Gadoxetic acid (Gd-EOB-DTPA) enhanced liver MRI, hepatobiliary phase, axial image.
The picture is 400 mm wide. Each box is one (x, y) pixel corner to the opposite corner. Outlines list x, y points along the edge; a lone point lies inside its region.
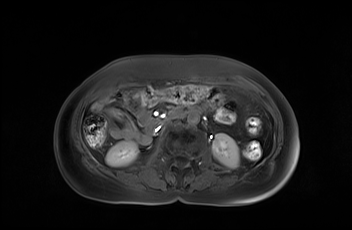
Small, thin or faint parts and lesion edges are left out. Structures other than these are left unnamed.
{"paraspinal musculature": "(117, 169) to (165, 189) and (165, 172) to (174, 183) and (184, 171) to (236, 190)"}